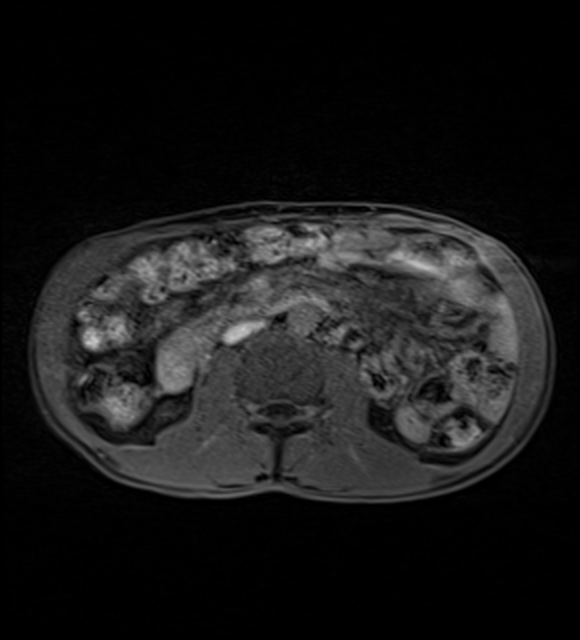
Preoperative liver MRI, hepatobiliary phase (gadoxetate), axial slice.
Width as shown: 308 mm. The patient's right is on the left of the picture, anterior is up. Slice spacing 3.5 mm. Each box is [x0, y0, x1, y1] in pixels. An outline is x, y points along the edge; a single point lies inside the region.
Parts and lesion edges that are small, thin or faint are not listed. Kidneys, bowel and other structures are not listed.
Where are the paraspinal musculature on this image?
Right paraspinal musculature: (236, 458). The left paraspinal musculature is seen at (352, 460).